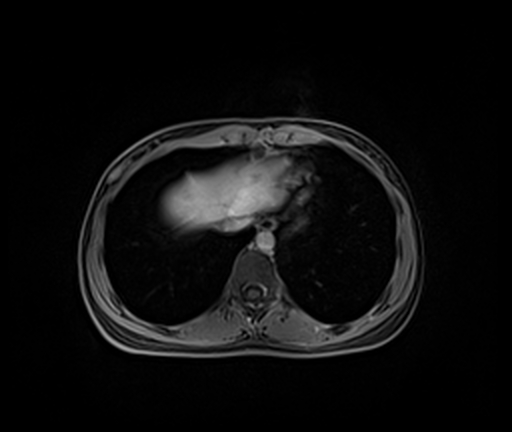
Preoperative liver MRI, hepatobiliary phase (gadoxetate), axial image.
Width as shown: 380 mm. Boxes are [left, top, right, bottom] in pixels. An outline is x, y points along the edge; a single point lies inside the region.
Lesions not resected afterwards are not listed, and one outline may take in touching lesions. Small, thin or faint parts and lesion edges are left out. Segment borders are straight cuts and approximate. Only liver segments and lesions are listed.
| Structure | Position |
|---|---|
| segment II | outline 248,166 261,166 269,170 273,183 279,190 279,199 273,205 260,207 249,215 240,215 242,170 |
| segment IV | outline 224,168 241,170 241,211 239,215 224,215 214,205 214,202 208,197 204,188 196,179 196,176 207,176 |
| segment VIII | outline 190,176 199,182 223,217 207,223 188,225 178,223 168,215 166,196 |
No lesion that was later resected is cut by this slice.